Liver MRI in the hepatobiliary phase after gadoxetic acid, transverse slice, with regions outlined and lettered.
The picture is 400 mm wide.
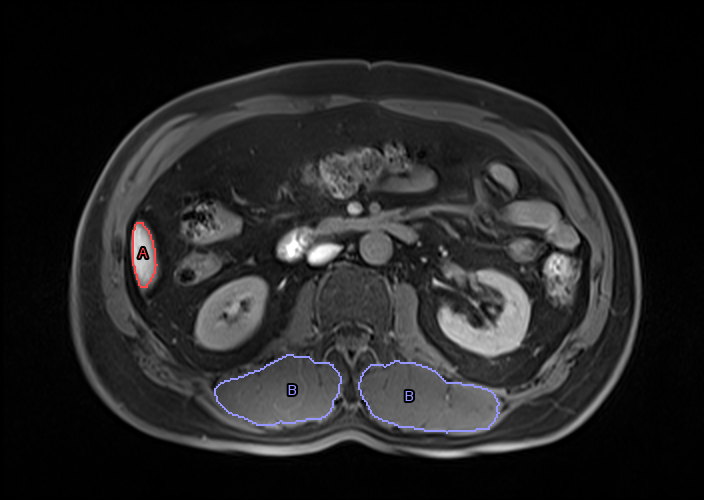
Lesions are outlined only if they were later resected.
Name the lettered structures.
A: liver
B: paraspinal muscle group